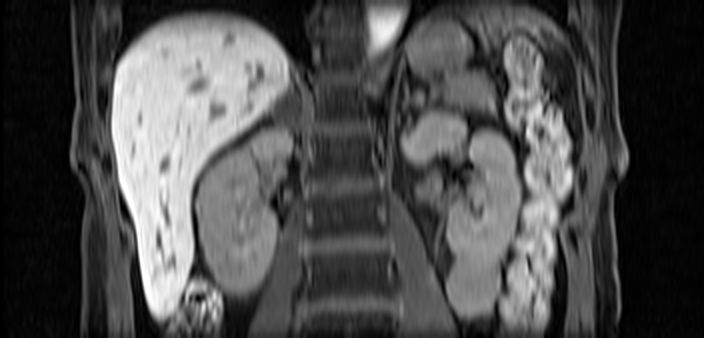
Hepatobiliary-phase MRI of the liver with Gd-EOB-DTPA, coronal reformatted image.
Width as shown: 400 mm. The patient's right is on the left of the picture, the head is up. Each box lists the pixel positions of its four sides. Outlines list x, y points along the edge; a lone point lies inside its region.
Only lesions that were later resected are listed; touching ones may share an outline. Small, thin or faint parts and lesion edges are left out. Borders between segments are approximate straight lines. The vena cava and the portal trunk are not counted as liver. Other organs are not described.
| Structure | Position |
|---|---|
| liver | outline (196, 11) (250, 21) (259, 32) (276, 37) (289, 64) (289, 88) (276, 105) (257, 110) (255, 125) (245, 126) (243, 135) (213, 157) (195, 180) (189, 207) (195, 241) (185, 289) (177, 310) (164, 321) (155, 321) (144, 294) (136, 223) (118, 178) (112, 141) (114, 80) (120, 59) (133, 42) (159, 21) (194, 16) |